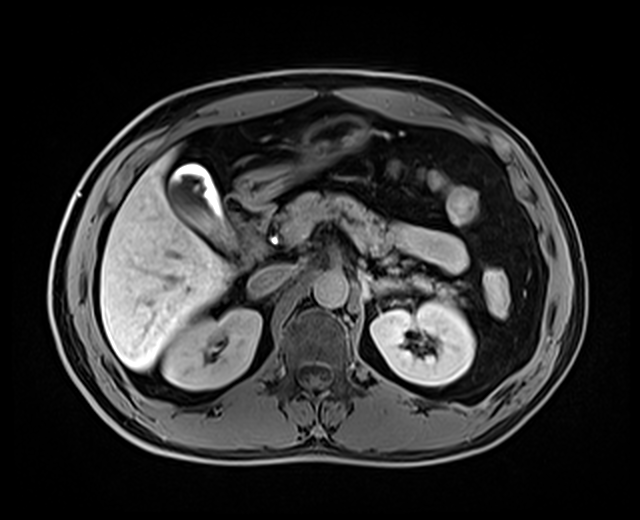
Hepatobiliary-phase MRI of the liver with Gd-EOB-DTPA, axial image.
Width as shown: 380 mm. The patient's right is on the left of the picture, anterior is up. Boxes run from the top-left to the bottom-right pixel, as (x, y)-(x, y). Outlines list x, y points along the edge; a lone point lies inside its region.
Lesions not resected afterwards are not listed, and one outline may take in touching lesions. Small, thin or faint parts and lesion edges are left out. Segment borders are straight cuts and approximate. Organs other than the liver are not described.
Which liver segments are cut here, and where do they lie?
Couinaud segment V is seen at outline (150, 168) (161, 174) (163, 195) (175, 217) (225, 266) (223, 289) (217, 295) (102, 311) (102, 260) (112, 224) (134, 184). Couinaud segment VI: outline (206, 296) (215, 297) (194, 309) (161, 346) (151, 365) (143, 369) (126, 365) (108, 339) (102, 321) (102, 312) (106, 310).